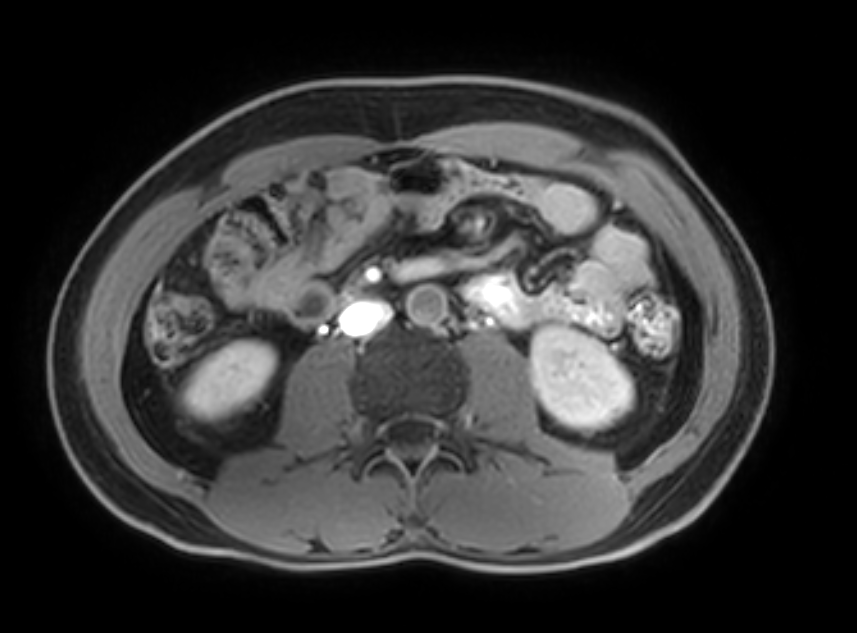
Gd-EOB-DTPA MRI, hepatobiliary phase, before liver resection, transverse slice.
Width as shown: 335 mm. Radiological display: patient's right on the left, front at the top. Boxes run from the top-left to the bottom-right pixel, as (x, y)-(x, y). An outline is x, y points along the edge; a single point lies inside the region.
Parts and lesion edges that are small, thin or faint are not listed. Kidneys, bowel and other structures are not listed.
{"right paraspinal muscle group (erector spinae)": "(210, 458)-(402, 550)", "left paraspinal muscle group (erector spinae)": "(426, 450)-(625, 551)"}